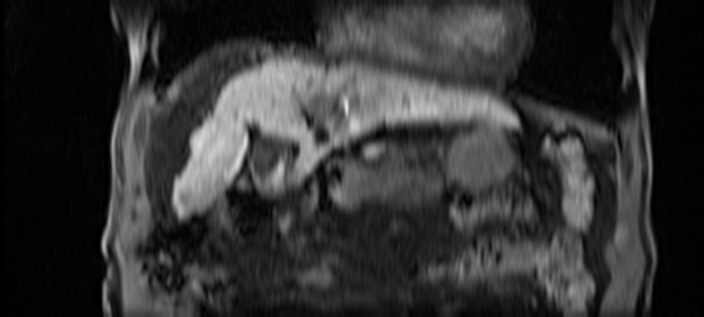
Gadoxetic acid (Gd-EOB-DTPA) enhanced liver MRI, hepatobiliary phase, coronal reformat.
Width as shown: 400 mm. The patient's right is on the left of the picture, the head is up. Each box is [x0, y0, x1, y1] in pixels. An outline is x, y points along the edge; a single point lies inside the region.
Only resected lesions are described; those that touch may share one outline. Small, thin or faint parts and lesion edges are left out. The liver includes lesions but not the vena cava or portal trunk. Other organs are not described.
The liver is seen at outline 269,58 327,69 368,63 439,85 487,85 485,93 517,120 514,126 484,115 378,121 319,157 298,189 290,181 302,144 245,126 233,178 206,205 179,216 174,186 192,157 194,133 214,114 230,80.